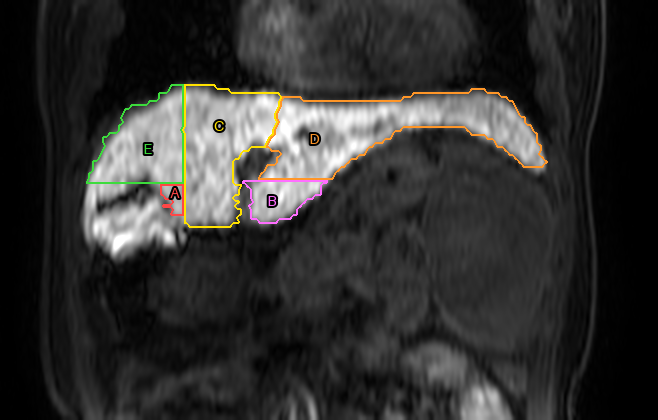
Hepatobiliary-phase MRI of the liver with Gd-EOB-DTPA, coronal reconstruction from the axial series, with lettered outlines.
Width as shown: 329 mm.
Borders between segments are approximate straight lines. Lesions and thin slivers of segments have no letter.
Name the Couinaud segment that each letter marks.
A: segment V
B: segment III
C: segment IV
D: segment II
E: segment VIII